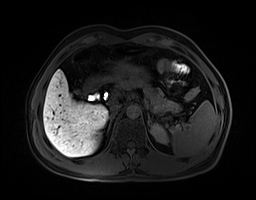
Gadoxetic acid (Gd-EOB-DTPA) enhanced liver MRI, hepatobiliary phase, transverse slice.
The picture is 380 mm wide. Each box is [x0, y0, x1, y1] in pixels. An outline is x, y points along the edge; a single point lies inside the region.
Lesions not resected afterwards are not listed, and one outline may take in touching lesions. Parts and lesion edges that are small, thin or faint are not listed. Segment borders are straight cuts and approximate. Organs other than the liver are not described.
{"S5": "outline 57,70 60,70 63,73 67,83 68,94 73,101 79,104 101,105 105,108 106,112 88,117 56,115 53,111 51,115 44,115 44,105 47,90 50,81", "S6": "outline 106,113 107,115 105,121 103,125 96,131 95,134 96,146 92,152 85,155 69,156 64,154 53,144 45,131 44,116 55,115 75,118 88,118"}
No resected lesion lies on this slice.